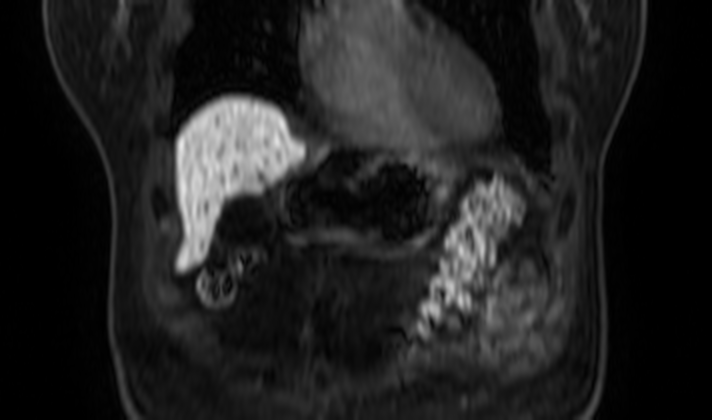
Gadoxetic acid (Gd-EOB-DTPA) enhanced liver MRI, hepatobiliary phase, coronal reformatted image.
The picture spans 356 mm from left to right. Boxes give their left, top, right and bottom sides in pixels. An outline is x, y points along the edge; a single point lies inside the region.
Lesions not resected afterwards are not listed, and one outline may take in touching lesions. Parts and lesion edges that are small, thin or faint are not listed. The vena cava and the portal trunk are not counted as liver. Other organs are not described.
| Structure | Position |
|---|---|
| liver | outline (229, 96) (258, 100) (276, 108) (289, 134) (303, 145) (303, 154) (298, 163) (260, 191) (227, 195) (205, 254) (196, 263) (179, 267) (184, 221) (178, 198) (178, 141) (195, 116) |
No resected lesion lies on this slice.